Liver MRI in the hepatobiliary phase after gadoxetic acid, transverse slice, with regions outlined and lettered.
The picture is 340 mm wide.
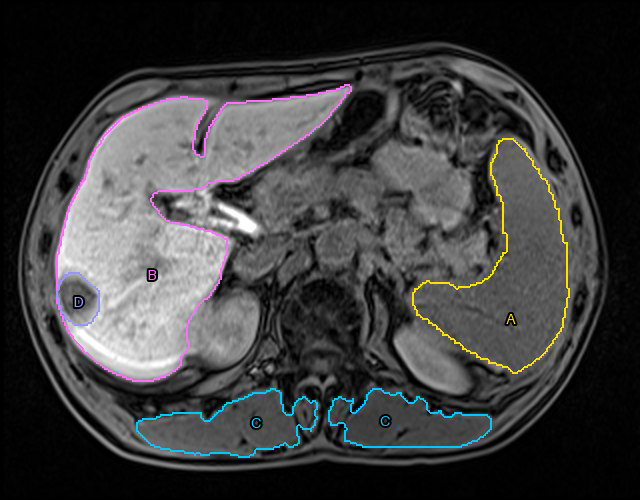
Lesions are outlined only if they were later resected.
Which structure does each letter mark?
A: spleen
B: liver
C: paraspinal musculature
D: focal liver lesion (later resected)